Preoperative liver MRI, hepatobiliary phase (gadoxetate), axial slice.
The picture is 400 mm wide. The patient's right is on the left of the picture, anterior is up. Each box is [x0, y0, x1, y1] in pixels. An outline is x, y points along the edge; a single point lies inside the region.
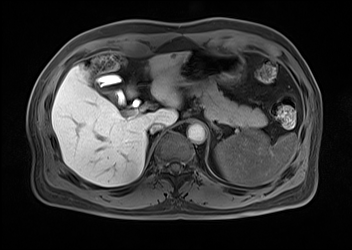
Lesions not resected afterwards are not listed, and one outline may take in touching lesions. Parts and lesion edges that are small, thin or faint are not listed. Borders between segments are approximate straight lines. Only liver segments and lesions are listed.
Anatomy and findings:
- Couinaud segment I: outline 162,108 175,109 175,110 178,113 178,116 176,120 169,126 166,126 159,123 154,123 149,126 146,121 145,115 149,112 155,112 157,110
- Couinaud segment III: outline 183,51 189,51 189,57 186,58 179,66 177,72 176,87 179,94 179,107 173,108 163,104 151,93 151,84 154,79 151,75 149,59 160,54
- Couinaud segment IV: outline 79,64 83,64 83,71 75,71 71,69 73,66 76,66
- Couinaud segment V: outline 70,70 75,72 85,72 88,85 110,101 123,117 130,119 144,116 148,126 146,134 59,143 52,127 51,112 55,95 64,77
- Couinaud segment VI: outline 146,135 147,144 145,148 142,172 137,178 124,185 101,186 81,177 63,161 60,150 60,144 63,143